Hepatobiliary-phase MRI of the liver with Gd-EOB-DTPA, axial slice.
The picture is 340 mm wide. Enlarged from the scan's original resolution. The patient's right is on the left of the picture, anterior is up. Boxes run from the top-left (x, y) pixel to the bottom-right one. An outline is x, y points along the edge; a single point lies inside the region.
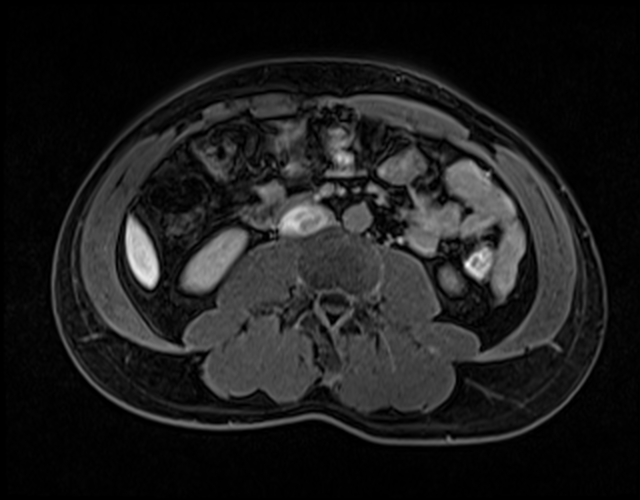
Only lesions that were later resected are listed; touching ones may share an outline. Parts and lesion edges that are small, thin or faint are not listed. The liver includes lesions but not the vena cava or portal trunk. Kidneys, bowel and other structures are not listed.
The liver lies at (126, 220) to (157, 285).
No resected lesion lies on this slice.